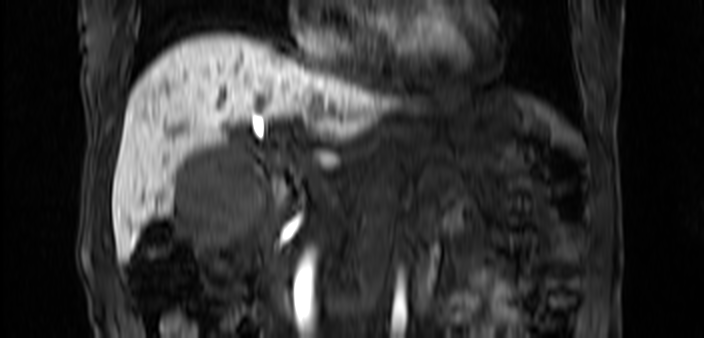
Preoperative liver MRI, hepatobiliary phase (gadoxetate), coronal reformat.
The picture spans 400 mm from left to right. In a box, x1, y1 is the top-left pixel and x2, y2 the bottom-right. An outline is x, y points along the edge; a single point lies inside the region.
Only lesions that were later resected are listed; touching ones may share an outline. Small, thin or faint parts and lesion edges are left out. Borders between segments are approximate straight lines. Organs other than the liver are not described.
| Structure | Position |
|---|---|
| segment I | outline 315,153 336,153 337,157 339,159 337,167 336,168 321,168 320,165 316,162 316,159 314,157 |
| segment II | outline 316,74 342,79 345,85 363,85 371,95 394,95 397,100 412,100 413,104 391,105 381,120 375,120 372,126 312,126 310,120 302,120 302,112 314,104 |
| segment III | outline 312,127 369,127 369,130 355,136 352,142 333,142 330,136 319,136 |
| segment IV | outline 268,48 292,58 301,69 310,69 315,74 315,93 313,104 295,120 275,120 272,126 261,126 262,91 274,77 272,54 |
| segment V | outline 121,142 249,143 269,180 261,220 238,237 195,237 184,230 178,210 167,210 141,223 127,262 119,263 112,186 |
| segment VIII | outline 207,26 234,26 237,32 263,38 263,46 271,54 273,77 261,91 259,125 229,133 240,137 240,142 123,142 132,85 164,48 191,32 204,32 |
| liver lesion | x1=172 y1=143 x2=269 y2=237; lying in segment V; 62 mm across on this slice; darker than the surrounding parenchyma |